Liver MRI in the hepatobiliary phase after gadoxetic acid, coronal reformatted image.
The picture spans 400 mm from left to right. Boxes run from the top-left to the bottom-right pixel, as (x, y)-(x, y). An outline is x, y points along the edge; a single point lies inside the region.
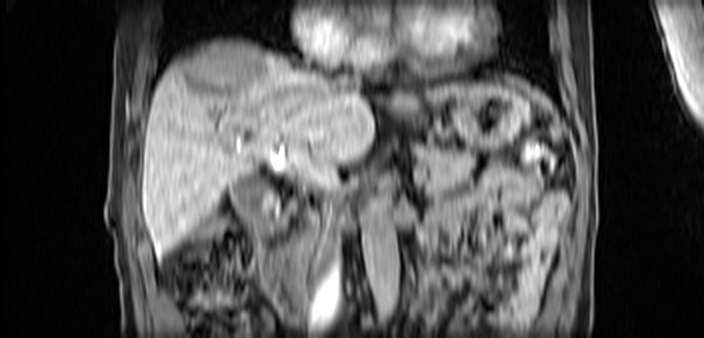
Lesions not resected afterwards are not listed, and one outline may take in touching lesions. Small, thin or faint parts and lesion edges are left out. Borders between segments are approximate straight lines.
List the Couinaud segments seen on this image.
Segments I, IV, V and VIII.
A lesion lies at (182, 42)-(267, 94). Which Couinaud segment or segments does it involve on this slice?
Segment VIII.
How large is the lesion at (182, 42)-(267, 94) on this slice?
About 50 mm.
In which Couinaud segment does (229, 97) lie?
Segment VIII (right anterior section, superior).
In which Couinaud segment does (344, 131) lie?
Segment I (caudate lobe).